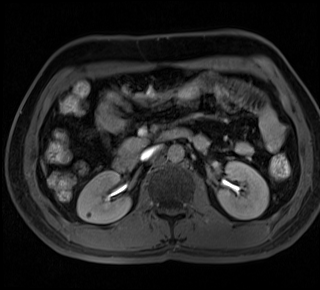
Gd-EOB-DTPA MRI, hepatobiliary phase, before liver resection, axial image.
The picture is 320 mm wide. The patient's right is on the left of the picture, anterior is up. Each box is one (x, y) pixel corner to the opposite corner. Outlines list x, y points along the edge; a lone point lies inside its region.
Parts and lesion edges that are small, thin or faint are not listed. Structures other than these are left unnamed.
{"right paraspinal musculature": "(75, 213) to (168, 250)", "left paraspinal musculature": "(174, 214) to (271, 248)"}